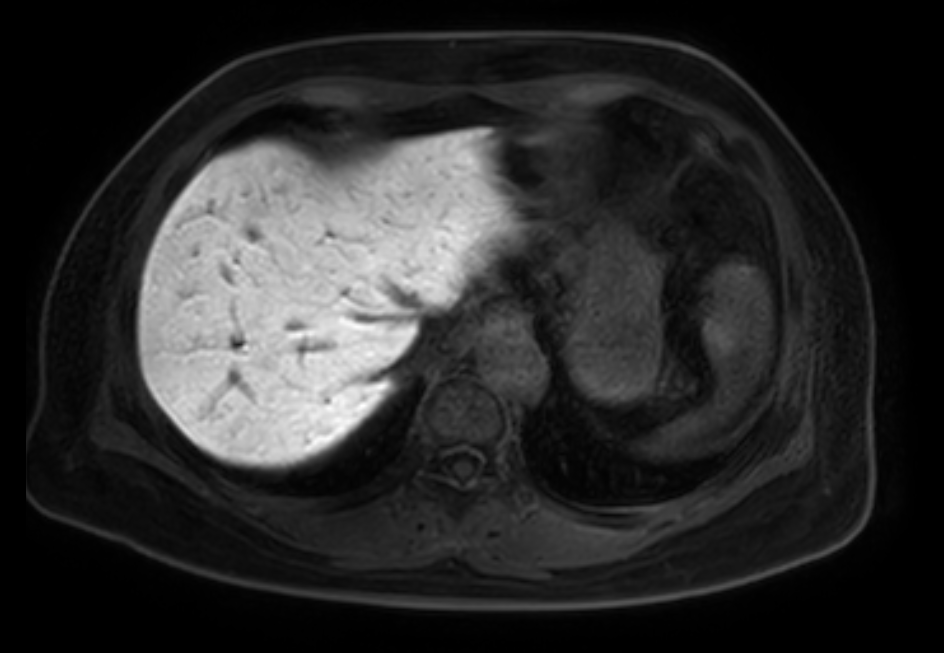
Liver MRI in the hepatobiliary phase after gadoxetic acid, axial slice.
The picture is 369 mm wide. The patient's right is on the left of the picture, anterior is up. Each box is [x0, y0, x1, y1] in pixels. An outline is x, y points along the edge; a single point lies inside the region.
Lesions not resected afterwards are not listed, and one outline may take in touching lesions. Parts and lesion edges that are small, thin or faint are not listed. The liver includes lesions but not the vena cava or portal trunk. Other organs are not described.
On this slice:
- Liver: [138, 131, 514, 463]
- Spleen: outline 731,267 744,267 755,275 773,308 766,373 731,423 694,444 648,453 642,447 647,438 679,418 700,414 719,394 721,370 709,347 703,310 710,284
No lesion that was later resected is cut by this slice.